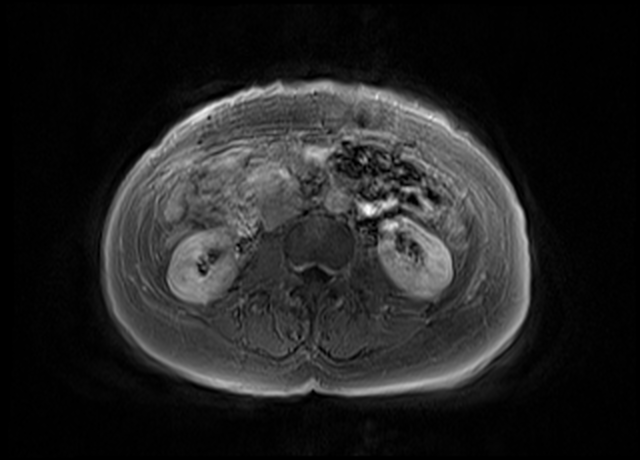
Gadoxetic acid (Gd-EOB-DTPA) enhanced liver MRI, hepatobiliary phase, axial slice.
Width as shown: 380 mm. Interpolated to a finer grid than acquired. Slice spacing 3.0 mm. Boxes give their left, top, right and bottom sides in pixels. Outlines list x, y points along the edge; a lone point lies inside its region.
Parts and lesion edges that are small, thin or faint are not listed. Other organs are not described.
{"right paraspinal musculature": "(251, 324)", "left paraspinal musculature": "(346, 338)"}